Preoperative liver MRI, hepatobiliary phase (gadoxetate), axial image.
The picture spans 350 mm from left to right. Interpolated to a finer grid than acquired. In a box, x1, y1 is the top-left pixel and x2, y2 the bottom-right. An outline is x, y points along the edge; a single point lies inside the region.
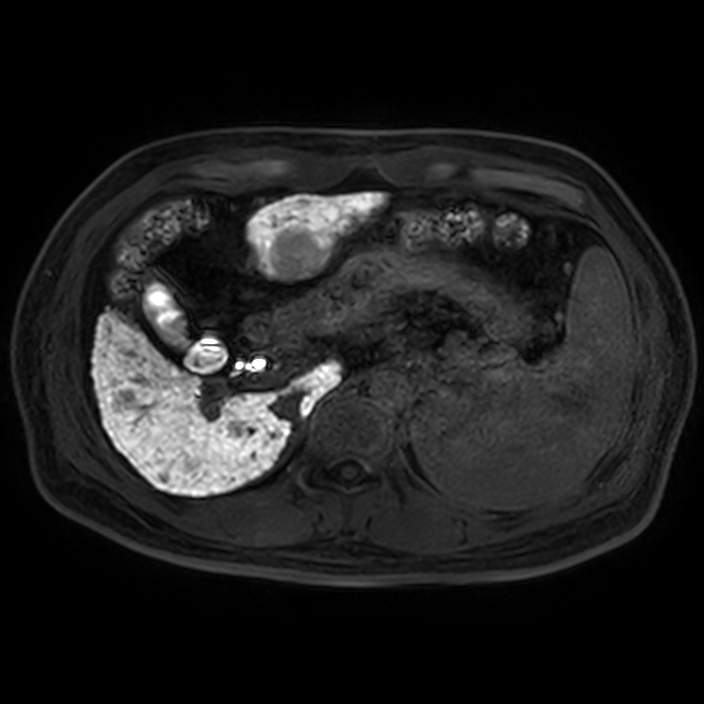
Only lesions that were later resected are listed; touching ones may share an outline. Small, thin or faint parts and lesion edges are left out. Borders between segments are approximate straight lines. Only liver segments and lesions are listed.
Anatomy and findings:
- Segment I: outline 326,362 335,362 339,366 339,381 335,387 317,400 317,405 311,408 306,419 300,413 300,402 306,394 296,387 294,382 316,366
- Segment III: outline 362,192 379,194 381,201 347,220 315,269 297,277 266,271 248,233 250,220 262,208 300,194 343,196
- Segment V: outline 104,314 139,332 170,366 195,384 203,421 118,449 104,425 92,377 96,326 and outline 256,392 267,392 275,397 220,415 222,408 230,400
- Segment VI: outline 276,396 279,399 267,407 278,420 293,422 291,437 275,463 257,479 229,493 184,495 162,491 120,451 204,420 215,422 222,414
- Focal liver lesion: x1=272 y1=226 x2=319 y2=277; in segment III; measuring 27 mm on this slice; hypointense to the surrounding liver